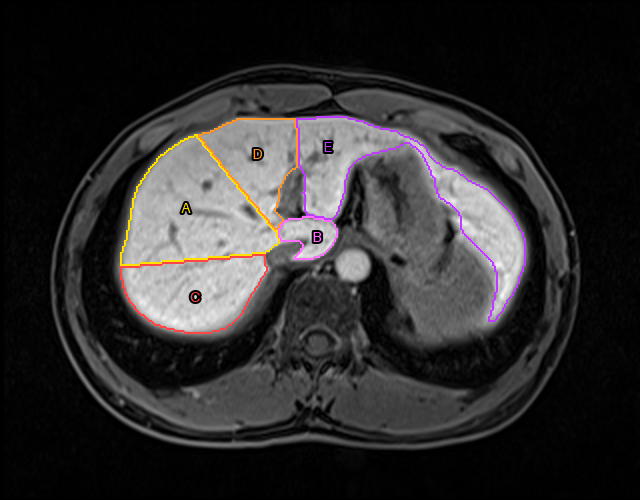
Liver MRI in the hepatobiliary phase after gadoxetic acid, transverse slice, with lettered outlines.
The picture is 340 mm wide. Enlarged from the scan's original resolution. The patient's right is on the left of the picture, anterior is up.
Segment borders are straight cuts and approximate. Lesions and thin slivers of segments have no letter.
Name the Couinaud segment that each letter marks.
A: segment VIII
B: segment I
C: segment VII
D: segment IV
E: segment III